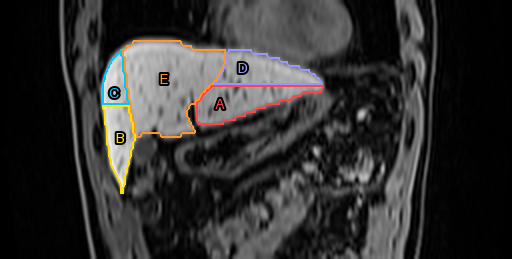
Liver MRI in the hepatobiliary phase after gadoxetic acid, coronal reformat, with lettered outlines.
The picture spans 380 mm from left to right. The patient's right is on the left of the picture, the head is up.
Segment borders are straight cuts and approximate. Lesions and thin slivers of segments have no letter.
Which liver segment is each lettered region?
A: Couinaud segment III
B: Couinaud segment V
C: Couinaud segment VIII
D: Couinaud segment II
E: Couinaud segment IV